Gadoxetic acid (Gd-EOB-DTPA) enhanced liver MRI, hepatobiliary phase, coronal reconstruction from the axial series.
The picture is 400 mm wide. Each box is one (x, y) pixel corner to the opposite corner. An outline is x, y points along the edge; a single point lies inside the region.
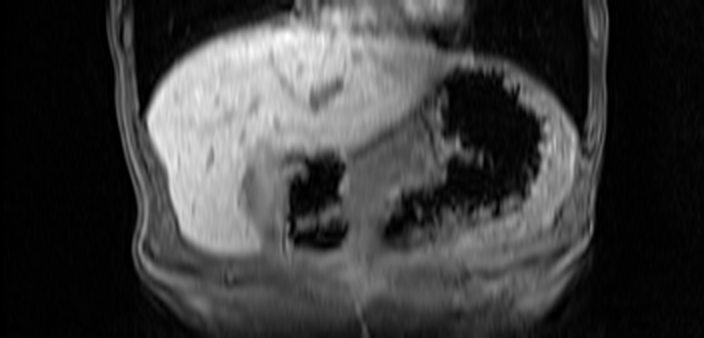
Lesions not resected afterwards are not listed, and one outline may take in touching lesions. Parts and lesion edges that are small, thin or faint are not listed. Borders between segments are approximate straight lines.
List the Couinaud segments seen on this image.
Segments 2, 3, 4, 5 and 8.
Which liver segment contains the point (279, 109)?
Segment 4.
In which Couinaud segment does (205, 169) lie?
Segment 5.